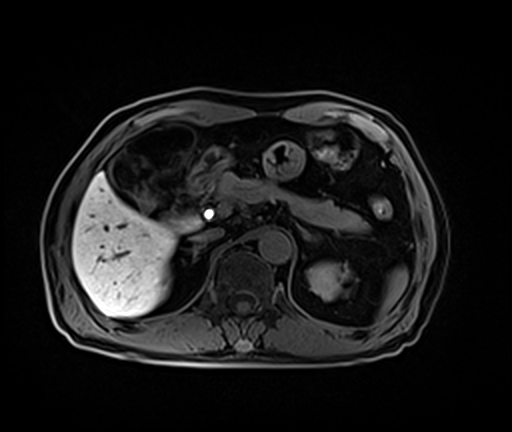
Liver MRI in the hepatobiliary phase after gadoxetic acid, axial image.
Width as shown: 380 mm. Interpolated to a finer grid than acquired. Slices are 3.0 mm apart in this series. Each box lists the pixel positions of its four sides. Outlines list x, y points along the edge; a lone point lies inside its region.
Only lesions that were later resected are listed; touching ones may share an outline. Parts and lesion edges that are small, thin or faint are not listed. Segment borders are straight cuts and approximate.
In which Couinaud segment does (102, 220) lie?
Couinaud segment V.
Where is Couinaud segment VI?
Outline (120, 244) (173, 244) (165, 266) (165, 293) (151, 309) (139, 315) (106, 315) (92, 301) (74, 267) (72, 246).
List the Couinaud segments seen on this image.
Couinaud segments V and VI.
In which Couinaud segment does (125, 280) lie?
Couinaud segment VI.